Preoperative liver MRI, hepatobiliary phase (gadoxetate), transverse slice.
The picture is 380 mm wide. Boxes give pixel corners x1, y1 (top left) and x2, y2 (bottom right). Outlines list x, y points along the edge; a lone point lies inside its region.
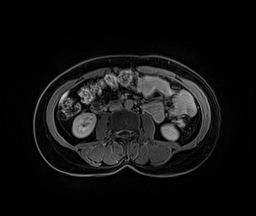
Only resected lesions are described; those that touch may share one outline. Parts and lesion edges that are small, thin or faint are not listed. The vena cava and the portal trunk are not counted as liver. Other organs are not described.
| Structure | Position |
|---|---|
| right paraspinal musculature | outline 114,144 120,146 123,149 123,154 113,164 106,163 103,160 94,160 94,163 100,163 98,166 94,166 83,157 82,152 86,148 92,147 99,149 104,145 113,148 |
| left paraspinal musculature | outline 137,144 140,147 147,144 154,144 170,148 170,156 165,162 159,164 153,164 150,159 142,163 138,163 134,158 132,160 133,155 130,152 131,146 |